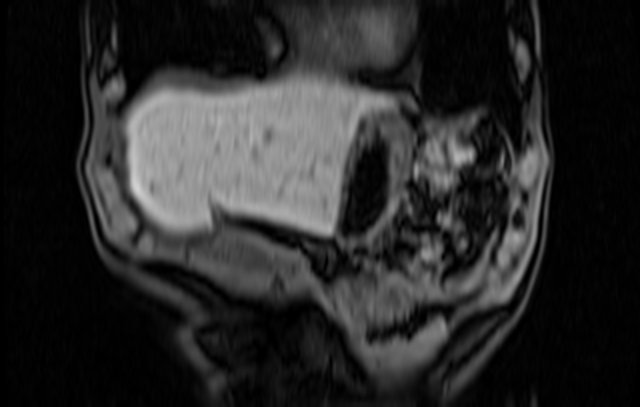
Preoperative liver MRI, hepatobiliary phase (gadoxetate), coronal reformat.
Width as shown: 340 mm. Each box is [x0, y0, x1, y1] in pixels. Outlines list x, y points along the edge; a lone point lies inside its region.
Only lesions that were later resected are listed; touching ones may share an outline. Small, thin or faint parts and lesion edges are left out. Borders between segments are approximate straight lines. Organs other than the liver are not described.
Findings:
- Segment II (left lateral section, superior): (306, 112)
- Segment III (left lateral section, inferior): (302, 190)
- Segment IV (left medial section): (174, 136)
No lesion that was later resected is cut by this slice.